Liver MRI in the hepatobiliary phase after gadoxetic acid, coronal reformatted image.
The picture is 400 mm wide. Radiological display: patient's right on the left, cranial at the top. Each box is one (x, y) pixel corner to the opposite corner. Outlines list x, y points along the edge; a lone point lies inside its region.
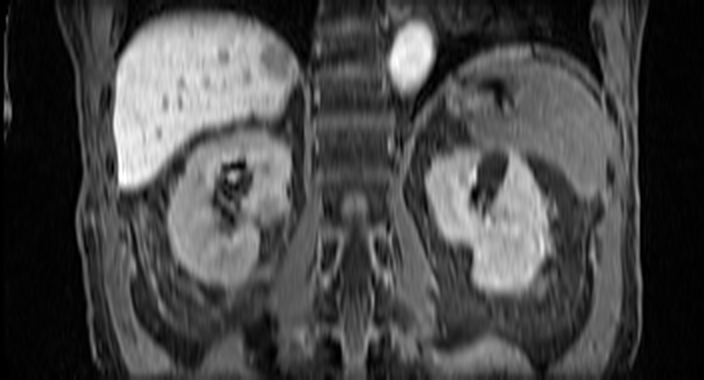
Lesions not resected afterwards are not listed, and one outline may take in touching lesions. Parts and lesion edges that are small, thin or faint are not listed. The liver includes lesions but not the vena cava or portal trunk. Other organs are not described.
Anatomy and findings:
- Liver: outline 170,11 231,11 233,16 252,16 258,26 266,26 289,48 293,77 287,80 287,93 278,110 255,110 251,120 231,120 228,126 195,131 161,164 161,172 148,184 140,189 119,189 112,117 120,59 130,46 130,38 138,35 139,26 155,16 168,16
- Spleen: outline 501,58 558,63 597,101 601,162 592,194 573,189 560,164 542,152 503,147 474,130 472,122 483,111 506,116 514,109 512,85 488,72 488,64
- Liver lesion: outline 263,42 274,42 279,53 293,54 289,64 293,75 292,78 283,78 280,73 266,72 264,64 260,61; 26 mm across on this slice; hypointense to the surrounding liver